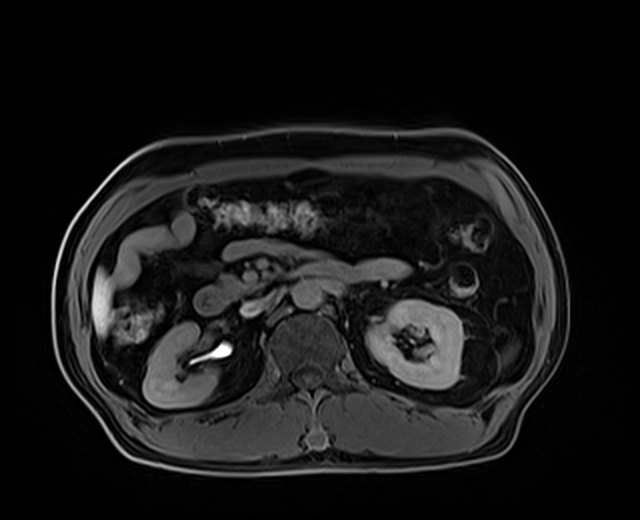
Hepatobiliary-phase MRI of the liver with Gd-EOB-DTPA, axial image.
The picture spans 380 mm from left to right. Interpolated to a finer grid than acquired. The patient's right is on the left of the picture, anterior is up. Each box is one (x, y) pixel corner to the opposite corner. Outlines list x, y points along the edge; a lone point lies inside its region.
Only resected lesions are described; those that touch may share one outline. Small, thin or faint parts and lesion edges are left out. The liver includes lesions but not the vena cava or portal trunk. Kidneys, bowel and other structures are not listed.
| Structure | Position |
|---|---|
| liver | outline 100,270 105,272 111,284 111,319 105,337 96,331 92,321 92,292 96,287 96,274 |
| right back muscle group (paraspinal) | outline 280,400 301,406 307,416 307,433 295,444 291,455 280,457 277,451 261,457 186,455 166,447 158,439 160,426 170,420 185,420 190,424 227,422 248,406 263,406 264,402 |
| left back muscle group (paraspinal) | outline 352,394 379,394 410,414 426,418 442,412 477,416 481,433 467,447 439,453 362,449 352,455 336,451 316,429 316,408 332,398 |
This slice passes through no resected lesion.